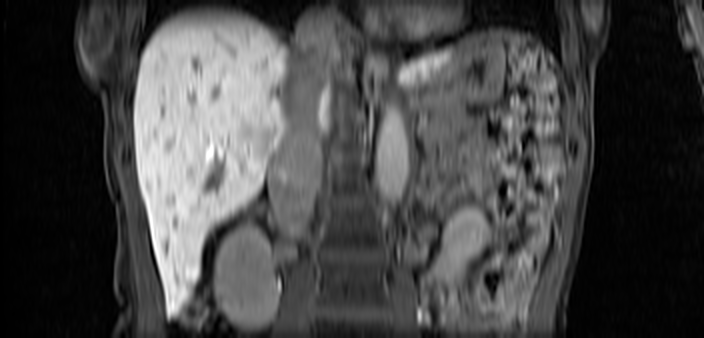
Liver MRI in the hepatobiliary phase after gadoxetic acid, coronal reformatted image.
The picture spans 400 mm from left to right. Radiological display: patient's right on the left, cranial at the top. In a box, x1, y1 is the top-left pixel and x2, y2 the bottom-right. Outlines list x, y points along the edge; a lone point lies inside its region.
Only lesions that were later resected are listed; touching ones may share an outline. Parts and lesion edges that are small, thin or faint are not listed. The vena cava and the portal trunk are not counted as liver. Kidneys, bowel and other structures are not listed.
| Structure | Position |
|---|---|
| liver | box x1=134 y1=11 x2=293 y2=320 and point (324, 104) and point (427, 67) |
This slice passes through no resected lesion.